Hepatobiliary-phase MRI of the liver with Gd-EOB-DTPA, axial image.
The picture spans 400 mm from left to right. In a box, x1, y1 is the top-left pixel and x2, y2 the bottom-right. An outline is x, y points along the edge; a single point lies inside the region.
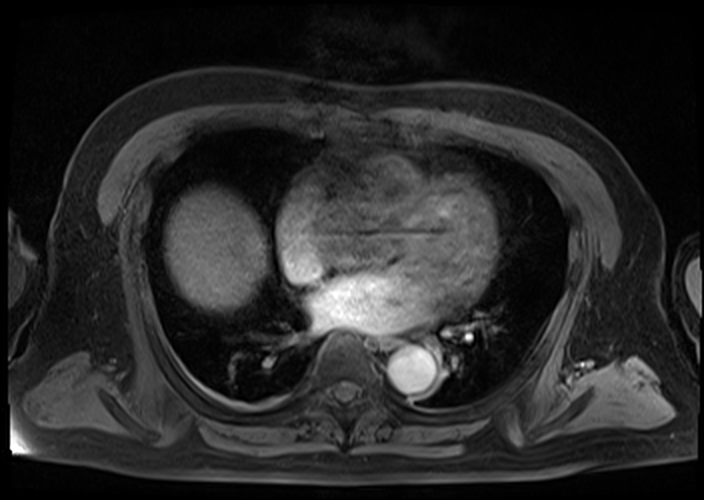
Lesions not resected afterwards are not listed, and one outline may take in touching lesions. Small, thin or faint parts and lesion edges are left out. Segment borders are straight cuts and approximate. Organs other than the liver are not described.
S4 occupies outline 204,194 219,194 220,196 225,196 226,198 233,200 251,219 248,219 245,215 242,215 241,213 238,213 237,211 234,211 221,203 218,203 215,199 212,199. S8 occupies outline 196,194 203,194 245,216 255,224 261,236 265,248 263,273 253,293 237,307 212,309 200,305 180,289 172,275 172,218 176,208.
No resected lesion lies on this slice.